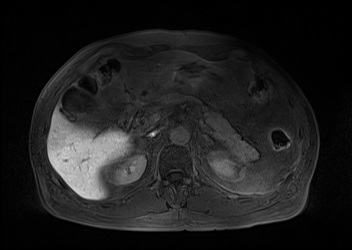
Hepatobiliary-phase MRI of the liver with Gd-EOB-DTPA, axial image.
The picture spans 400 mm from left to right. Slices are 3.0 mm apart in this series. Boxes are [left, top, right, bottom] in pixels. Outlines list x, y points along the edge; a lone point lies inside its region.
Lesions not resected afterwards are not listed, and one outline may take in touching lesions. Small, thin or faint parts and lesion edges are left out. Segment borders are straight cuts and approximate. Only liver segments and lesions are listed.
Segment V is seen at outline 56,105 58,105 58,111 60,114 75,126 92,132 95,135 98,135 104,131 118,129 127,137 128,144 52,163 48,153 48,139. Segment VI is seen at outline 125,145 128,145 128,146 121,154 109,160 107,163 104,163 98,169 99,178 107,191 107,196 100,198 87,198 80,195 66,182 52,164.